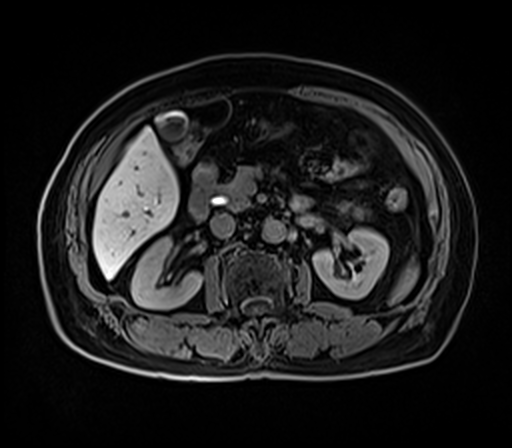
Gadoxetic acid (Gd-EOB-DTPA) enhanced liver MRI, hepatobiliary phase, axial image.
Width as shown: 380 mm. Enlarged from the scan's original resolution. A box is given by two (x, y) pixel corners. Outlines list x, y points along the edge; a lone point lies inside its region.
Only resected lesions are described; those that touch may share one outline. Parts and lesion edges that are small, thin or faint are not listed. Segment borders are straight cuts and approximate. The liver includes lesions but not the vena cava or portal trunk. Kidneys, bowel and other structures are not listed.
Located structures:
- Liver: (94, 128)-(177, 279)
- Spleen: outline (410, 264) (415, 264) (417, 266) (417, 275) (413, 280) (413, 285) (409, 288) (407, 295) (399, 303) (390, 305) (388, 300) (394, 295) (396, 286) (400, 283) (402, 272)
- Right paraspinal musculature: (132, 318)-(251, 359)
- Left paraspinal musculature: (270, 320)-(381, 357)
No lesion that was later resected is cut by this slice.